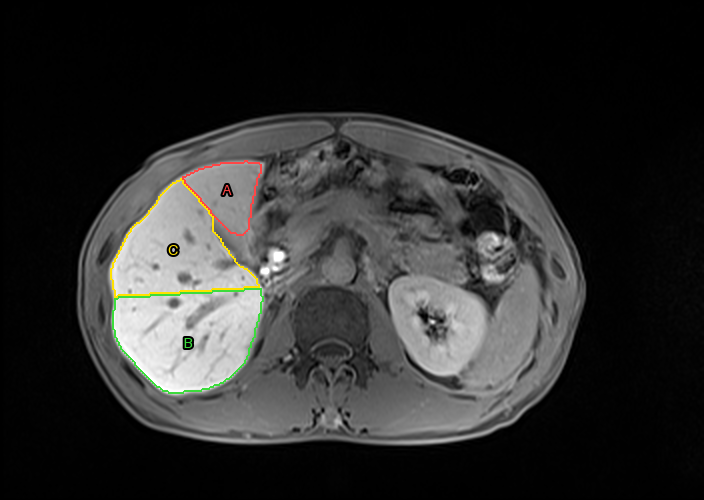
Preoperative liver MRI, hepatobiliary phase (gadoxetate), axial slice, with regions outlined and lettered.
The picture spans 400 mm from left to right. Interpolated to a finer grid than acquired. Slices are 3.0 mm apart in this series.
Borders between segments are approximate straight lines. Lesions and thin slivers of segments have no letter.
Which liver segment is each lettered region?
A: segment IV
B: segment VI
C: segment V